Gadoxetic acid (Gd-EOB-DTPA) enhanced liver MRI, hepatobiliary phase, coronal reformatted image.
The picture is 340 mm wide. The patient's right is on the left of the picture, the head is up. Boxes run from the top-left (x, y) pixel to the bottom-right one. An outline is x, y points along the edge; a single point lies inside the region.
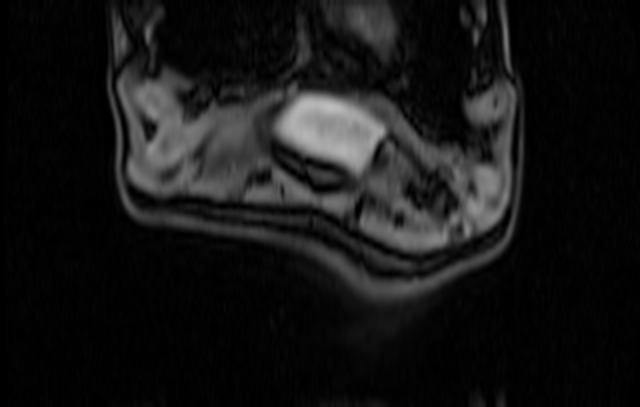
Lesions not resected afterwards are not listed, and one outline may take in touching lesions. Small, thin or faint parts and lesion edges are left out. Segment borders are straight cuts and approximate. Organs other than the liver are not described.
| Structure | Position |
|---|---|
| S2 | outline 299,96 336,96 339,102 352,102 377,124 382,124 385,134 375,137 372,152 307,152 304,146 287,140 278,128 282,114 |
| S3 | outline 305,152 371,153 371,162 363,165 360,174 347,174 336,163 325,163 322,157 301,157 |